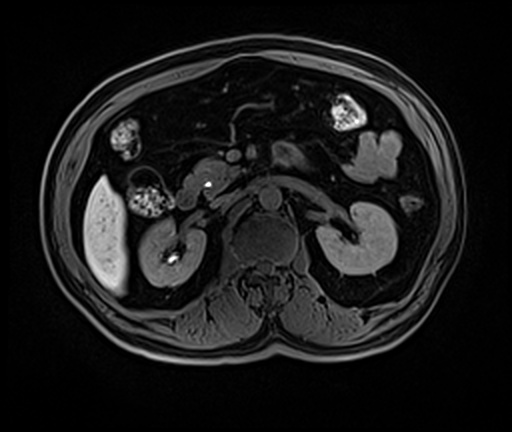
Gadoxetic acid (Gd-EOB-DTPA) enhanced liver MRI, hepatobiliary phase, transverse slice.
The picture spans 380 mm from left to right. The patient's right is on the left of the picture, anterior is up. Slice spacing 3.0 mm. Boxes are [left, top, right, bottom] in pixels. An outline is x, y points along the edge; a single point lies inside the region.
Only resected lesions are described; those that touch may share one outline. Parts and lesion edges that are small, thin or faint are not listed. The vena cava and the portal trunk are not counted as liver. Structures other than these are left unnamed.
{"liver": "outline 102,176 107,178 111,189 123,198 123,253 127,258 129,274 125,284 125,295 106,289 96,279 84,245 86,206 96,182", "right paraspinal muscle group (erector spinae)": "outline 228,292 242,300 246,294 257,296 257,307 253,303 247,306 259,320 251,335 221,347 196,347 176,337 176,318 202,304 203,319 213,326 212,302", "left paraspinal muscle group (erector spinae)": "outline 276,290 287,290 285,299 288,302 303,290 310,298 315,298 324,310 328,302 337,304 340,308 363,318 363,329 355,337 337,343 310,341 282,323 282,314 286,306 272,301"}
This slice passes through no resected lesion.